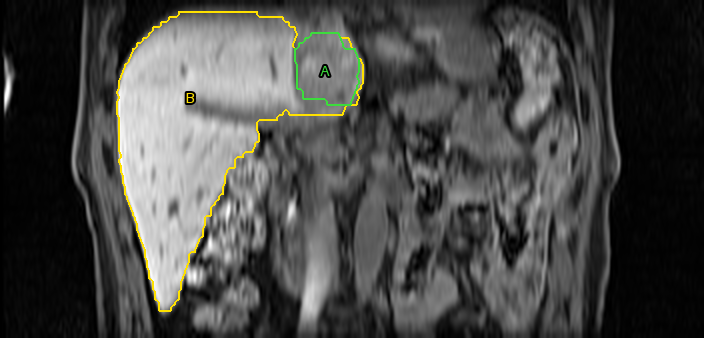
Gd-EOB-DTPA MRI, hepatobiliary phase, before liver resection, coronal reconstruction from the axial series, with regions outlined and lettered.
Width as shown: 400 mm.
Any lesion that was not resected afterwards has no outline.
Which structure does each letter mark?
A: focal liver lesion (later resected)
B: liver